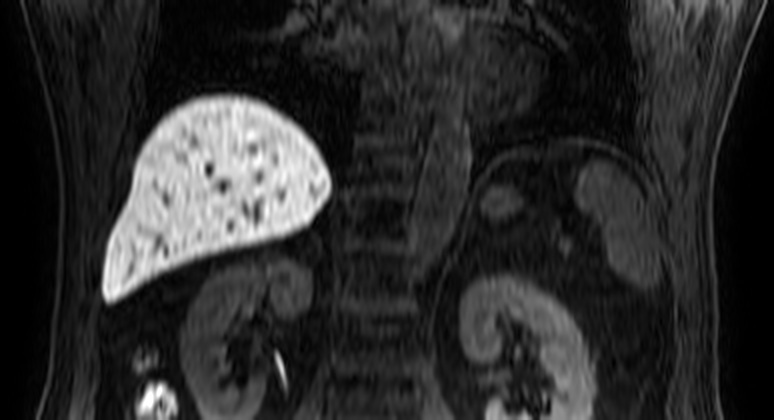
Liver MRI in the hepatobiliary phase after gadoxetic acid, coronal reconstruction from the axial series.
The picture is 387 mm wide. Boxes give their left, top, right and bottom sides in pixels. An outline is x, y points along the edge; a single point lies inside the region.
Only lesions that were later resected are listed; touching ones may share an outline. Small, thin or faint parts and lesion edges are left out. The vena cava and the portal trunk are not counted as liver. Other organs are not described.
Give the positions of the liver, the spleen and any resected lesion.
The liver occupies outline (225, 92) (231, 96) (250, 96) (296, 124) (329, 177) (327, 194) (300, 227) (289, 227) (270, 239) (225, 247) (166, 271) (153, 271) (109, 299) (102, 294) (102, 269) (112, 233) (130, 198) (140, 149) (154, 125) (181, 104) (199, 96) (222, 96). Spleen: outline (595, 160) (612, 160) (639, 193) (641, 206) (651, 221) (651, 242) (661, 273) (661, 282) (654, 287) (637, 287) (614, 270) (606, 258) (600, 217) (576, 198) (578, 177).
No resected lesion lies on this slice.